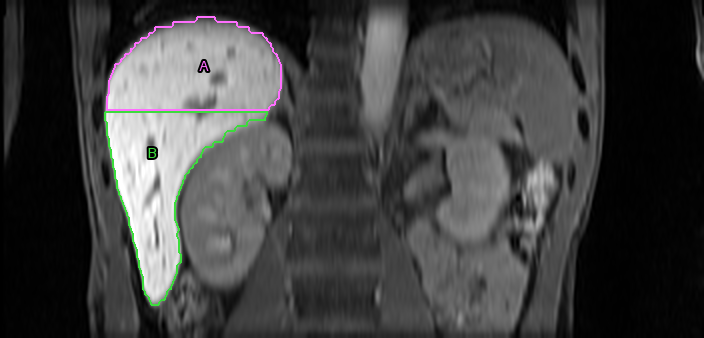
Preoperative liver MRI, hepatobiliary phase (gadoxetate), coronal reconstruction from the axial series, with lettered outlines.
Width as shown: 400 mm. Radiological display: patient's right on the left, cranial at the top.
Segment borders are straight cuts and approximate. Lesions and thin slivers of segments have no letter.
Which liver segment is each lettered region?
A: segment VII
B: segment VI